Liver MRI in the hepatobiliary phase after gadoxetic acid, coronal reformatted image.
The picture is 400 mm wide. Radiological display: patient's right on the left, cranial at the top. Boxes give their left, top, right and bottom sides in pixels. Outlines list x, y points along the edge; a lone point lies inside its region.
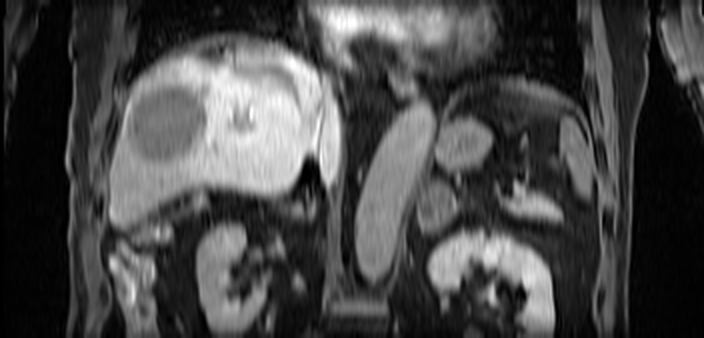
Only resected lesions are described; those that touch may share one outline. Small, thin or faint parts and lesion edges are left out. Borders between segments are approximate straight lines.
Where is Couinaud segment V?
left=110, top=132, right=303, bottom=226.
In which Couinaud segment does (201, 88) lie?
Couinaud segment VIII.
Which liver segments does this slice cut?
Couinaud segments I, V, VII and VIII.
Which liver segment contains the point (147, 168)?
Couinaud segment V.
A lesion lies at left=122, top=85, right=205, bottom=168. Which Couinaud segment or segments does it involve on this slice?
Couinaud segment VIII with extension into Couinaud segment V.
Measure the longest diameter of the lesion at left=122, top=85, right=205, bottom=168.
About 54 mm.